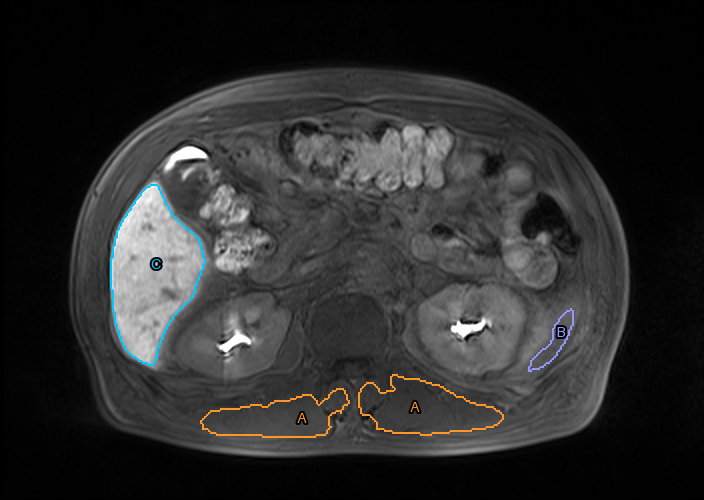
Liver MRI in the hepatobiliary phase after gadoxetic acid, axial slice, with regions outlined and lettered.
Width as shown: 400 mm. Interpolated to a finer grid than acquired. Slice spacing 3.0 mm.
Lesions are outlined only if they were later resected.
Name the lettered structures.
A: paraspinal musculature
B: spleen
C: liver